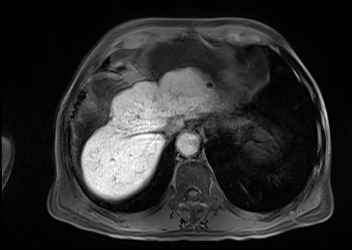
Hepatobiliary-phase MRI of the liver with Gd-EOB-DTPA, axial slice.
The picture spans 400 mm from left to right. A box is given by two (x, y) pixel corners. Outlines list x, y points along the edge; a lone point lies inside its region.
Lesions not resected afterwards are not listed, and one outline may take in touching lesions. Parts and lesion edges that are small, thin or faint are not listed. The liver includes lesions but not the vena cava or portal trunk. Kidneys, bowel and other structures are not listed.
The liver occupies outline (186, 68) (194, 68) (210, 77) (218, 93) (218, 106) (204, 116) (191, 118) (181, 114) (169, 116) (163, 125) (155, 132) (162, 138) (163, 143) (154, 167) (144, 182) (132, 192) (116, 198) (105, 197) (96, 193) (85, 180) (82, 154) (88, 140) (112, 119) (114, 98) (139, 82) (157, 84) (166, 73).
No resected lesion lies on this slice.